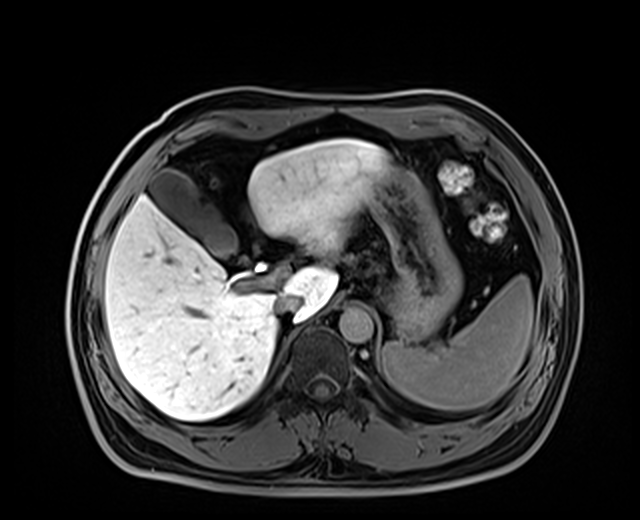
Gadoxetic acid (Gd-EOB-DTPA) enhanced liver MRI, hepatobiliary phase, transverse slice.
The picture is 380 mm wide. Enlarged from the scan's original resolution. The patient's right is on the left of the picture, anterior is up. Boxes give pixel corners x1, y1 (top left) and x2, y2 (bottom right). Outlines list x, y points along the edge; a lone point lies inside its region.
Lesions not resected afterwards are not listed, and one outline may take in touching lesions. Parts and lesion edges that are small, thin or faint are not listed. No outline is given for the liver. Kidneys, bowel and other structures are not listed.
{"spleen": "outline 516,278 525,280 529,290 529,325 521,359 505,385 483,401 442,405 418,399 390,379 382,363 384,346 399,344 424,360 441,360"}